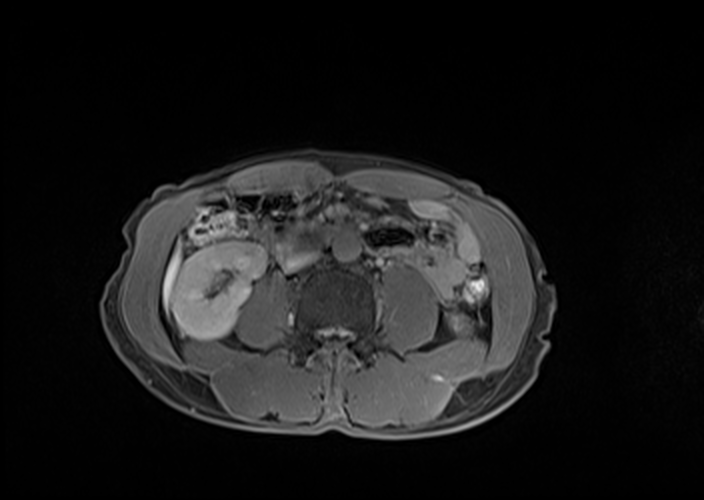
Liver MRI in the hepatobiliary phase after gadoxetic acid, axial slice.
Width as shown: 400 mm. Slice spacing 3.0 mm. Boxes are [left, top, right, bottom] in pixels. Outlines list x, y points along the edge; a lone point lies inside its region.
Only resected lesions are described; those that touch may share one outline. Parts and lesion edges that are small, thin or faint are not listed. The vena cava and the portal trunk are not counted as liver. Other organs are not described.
{"right paraspinal musculature": "(251, 391)", "left paraspinal musculature": "outline 382,352 391,354 398,362 409,360 424,378 445,388 445,401 427,425 366,427 350,417 350,394 340,385 340,372 353,366 363,374 380,359"}
This slice passes through no resected lesion.